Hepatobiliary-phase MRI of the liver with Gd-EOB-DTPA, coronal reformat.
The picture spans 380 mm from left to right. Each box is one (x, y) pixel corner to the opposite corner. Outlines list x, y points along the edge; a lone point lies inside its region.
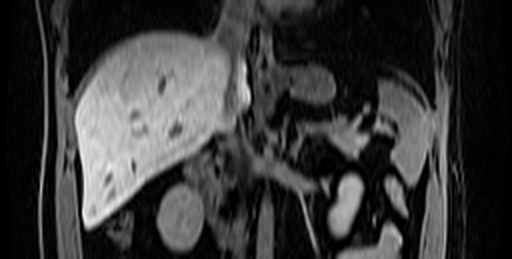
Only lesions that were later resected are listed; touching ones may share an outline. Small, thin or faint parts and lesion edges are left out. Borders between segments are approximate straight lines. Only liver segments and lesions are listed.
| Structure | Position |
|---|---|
| segment 1 | (236, 61) to (249, 108) |
| segment 5 | (76, 113) to (215, 226) |
| segment 8 | (78, 32) to (227, 112) |